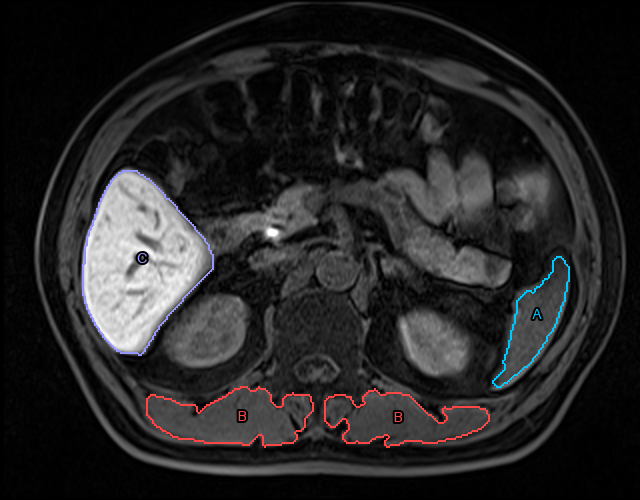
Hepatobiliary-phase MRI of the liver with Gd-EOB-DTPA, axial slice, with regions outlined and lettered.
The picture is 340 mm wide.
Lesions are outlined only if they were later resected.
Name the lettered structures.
A: spleen
B: back muscle group (paraspinal)
C: liver